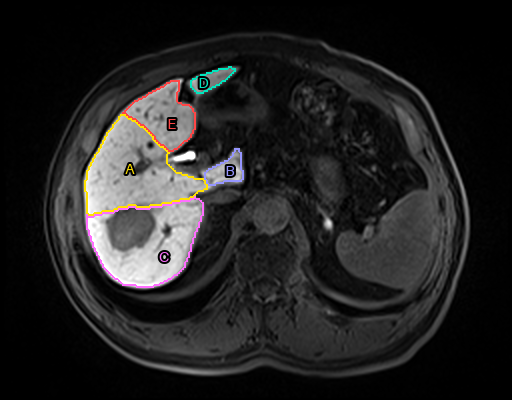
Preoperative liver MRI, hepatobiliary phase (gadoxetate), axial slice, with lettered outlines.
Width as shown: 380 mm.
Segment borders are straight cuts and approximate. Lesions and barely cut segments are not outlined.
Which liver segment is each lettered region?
A: segment V (right anterior section, inferior)
B: segment I (caudate lobe)
C: segment VI (right posterior section, inferior)
D: segment III (left lateral section, inferior)
E: segment IV (left medial section)